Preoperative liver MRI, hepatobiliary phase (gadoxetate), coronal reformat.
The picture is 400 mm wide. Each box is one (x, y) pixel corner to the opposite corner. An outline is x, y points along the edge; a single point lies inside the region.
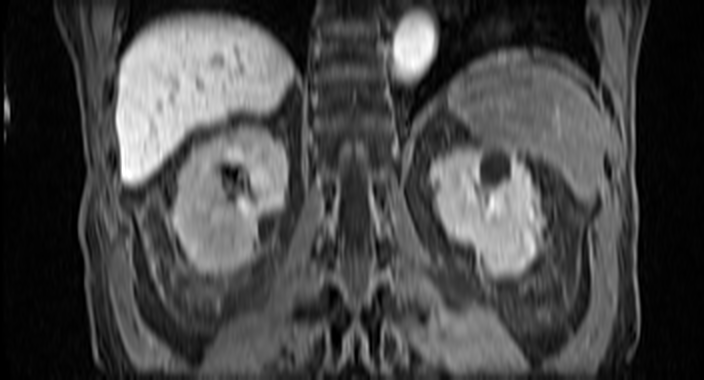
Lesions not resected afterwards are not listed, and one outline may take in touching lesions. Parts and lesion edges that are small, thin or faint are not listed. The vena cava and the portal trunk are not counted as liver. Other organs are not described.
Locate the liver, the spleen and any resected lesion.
The liver lies at (114, 11) to (289, 184). The spleen lies at (450, 58) to (599, 194).
No resected lesion lies on this slice.